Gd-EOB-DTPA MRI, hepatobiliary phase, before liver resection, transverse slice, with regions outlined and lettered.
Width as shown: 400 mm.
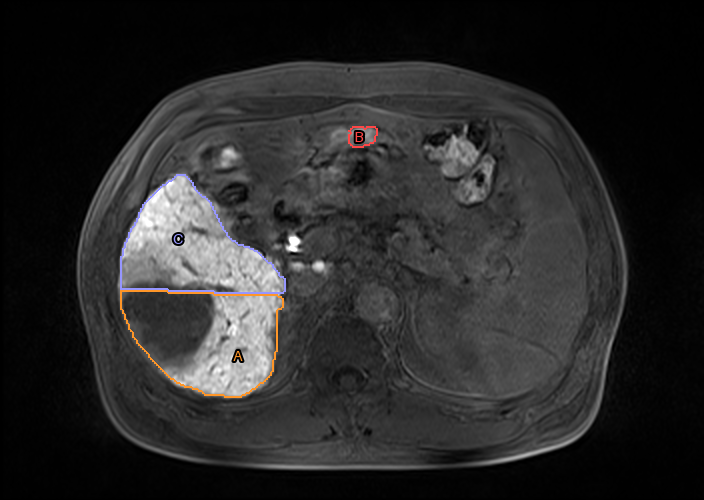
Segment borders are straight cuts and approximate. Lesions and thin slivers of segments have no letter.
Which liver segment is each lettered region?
A: segment VI
B: segment III
C: segment V